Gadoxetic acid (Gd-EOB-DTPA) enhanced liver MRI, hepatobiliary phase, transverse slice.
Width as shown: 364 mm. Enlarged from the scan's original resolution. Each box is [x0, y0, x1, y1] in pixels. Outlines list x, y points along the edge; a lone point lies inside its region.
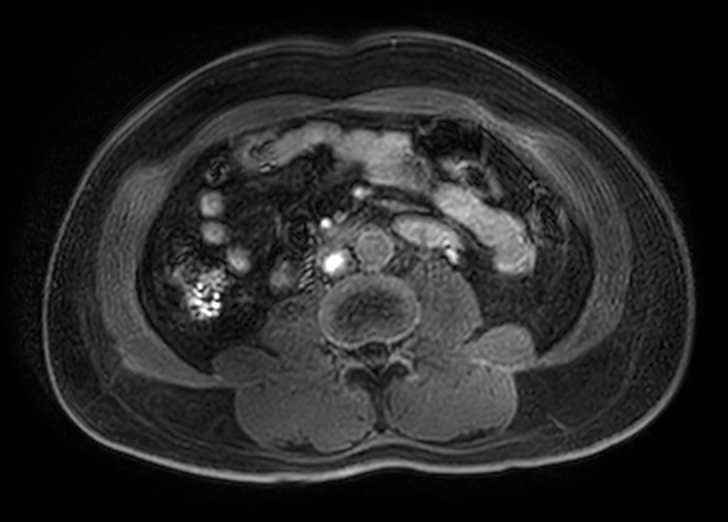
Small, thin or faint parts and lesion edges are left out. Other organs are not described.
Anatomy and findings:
- Right paraspinal muscle group (erector spinae): outline 294,376 320,386 357,390 363,413 355,419 365,424 365,437 343,449 327,451 318,449 307,435 276,439 269,445 260,445 248,437 236,419 238,390
- Left paraspinal muscle group (erector spinae): outline 430,368 505,370 515,390 515,411 507,429 478,427 458,433 451,441 426,441 400,429 392,415 394,388 417,380